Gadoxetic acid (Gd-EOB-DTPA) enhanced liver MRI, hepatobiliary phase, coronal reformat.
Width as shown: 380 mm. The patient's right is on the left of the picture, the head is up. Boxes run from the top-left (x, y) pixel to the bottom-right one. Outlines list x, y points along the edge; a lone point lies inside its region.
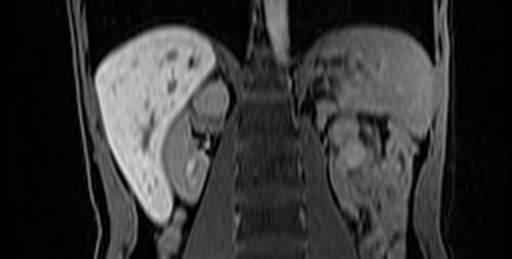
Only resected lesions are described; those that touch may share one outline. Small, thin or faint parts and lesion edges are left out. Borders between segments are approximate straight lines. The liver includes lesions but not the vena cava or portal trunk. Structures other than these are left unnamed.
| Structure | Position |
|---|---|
| liver | outline 167,24 180,24 182,28 190,28 204,36 215,59 207,75 191,90 165,130 159,156 171,195 171,209 164,222 155,222 132,189 108,140 96,74 102,61 114,49 120,49 127,40 135,40 141,32 165,28 |
| spleen | outline 353,24 400,28 425,49 435,79 431,82 433,112 424,137 415,137 406,124 376,104 380,90 374,84 358,83 367,73 382,69 350,55 350,37 340,29 |
No resected lesion lies on this slice.